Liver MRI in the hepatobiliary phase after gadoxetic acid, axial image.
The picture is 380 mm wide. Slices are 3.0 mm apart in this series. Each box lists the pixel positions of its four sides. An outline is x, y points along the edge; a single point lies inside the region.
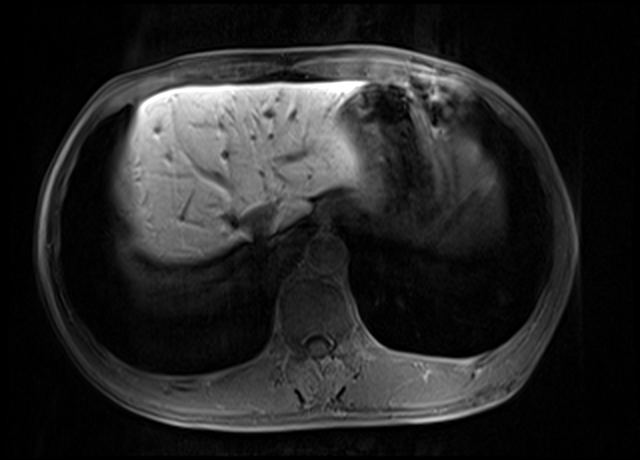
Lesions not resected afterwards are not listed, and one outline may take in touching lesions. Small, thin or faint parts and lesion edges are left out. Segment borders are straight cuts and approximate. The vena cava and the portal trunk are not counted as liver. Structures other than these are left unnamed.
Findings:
- Liver: outline (352, 80) (361, 80) (363, 87) (354, 87) (339, 104) (337, 119) (359, 156) (363, 183) (334, 185) (308, 197) (309, 211) (287, 225) (274, 223) (276, 206) (271, 201) (264, 201) (239, 217) (230, 217) (229, 225) (239, 235) (221, 249) (203, 257) (164, 261) (134, 245) (134, 224) (120, 205) (116, 178) (136, 114) (146, 100) (186, 86)
No lesion that was later resected is cut by this slice.